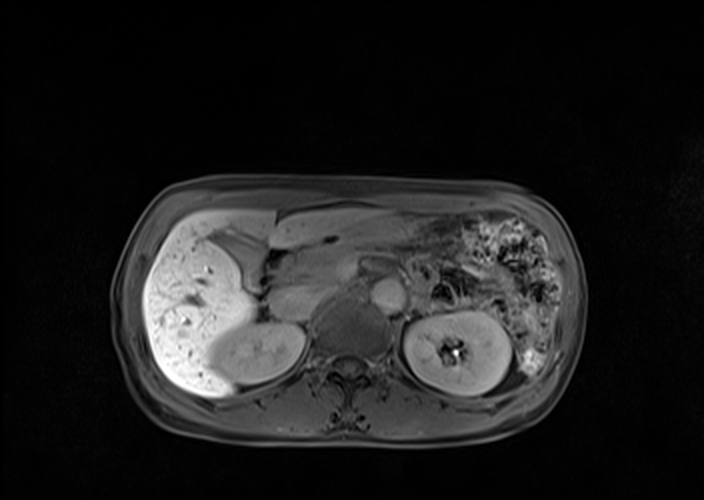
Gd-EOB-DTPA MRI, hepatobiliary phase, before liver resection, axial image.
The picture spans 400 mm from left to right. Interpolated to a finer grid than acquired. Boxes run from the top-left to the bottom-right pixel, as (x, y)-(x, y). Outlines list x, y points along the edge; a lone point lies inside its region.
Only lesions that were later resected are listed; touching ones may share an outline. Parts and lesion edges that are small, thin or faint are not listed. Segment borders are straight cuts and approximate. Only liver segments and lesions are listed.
Segment 3 is seen at outline (344, 208) (385, 208) (389, 210) (389, 213) (382, 213) (361, 223) (348, 225) (341, 231) (326, 233) (321, 239) (308, 241) (295, 247) (272, 247) (270, 245) (270, 230) (286, 216) (305, 214) (316, 210) (343, 210). Segment 4: outline (204, 210) (247, 210) (248, 212) (275, 212) (275, 223) (269, 230) (269, 239) (254, 237) (247, 231) (238, 229) (237, 227) (230, 227) (229, 229) (218, 231) (200, 215). Segment 5 lies at outline (192, 212) (199, 212) (213, 228) (207, 234) (207, 241) (225, 252) (237, 266) (239, 287) (253, 296) (255, 315) (220, 333) (209, 344) (207, 353) (160, 369) (154, 361) (146, 320) (142, 317) (144, 286) (168, 234). Segment 6 occupies outline (204, 354) (209, 354) (210, 368) (215, 368) (231, 380) (231, 397) (202, 397) (186, 393) (162, 373) (166, 368).
No lesion that was later resected is cut by this slice.